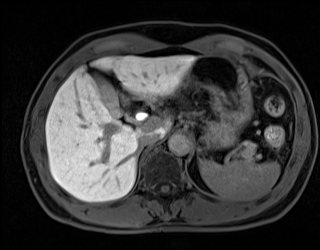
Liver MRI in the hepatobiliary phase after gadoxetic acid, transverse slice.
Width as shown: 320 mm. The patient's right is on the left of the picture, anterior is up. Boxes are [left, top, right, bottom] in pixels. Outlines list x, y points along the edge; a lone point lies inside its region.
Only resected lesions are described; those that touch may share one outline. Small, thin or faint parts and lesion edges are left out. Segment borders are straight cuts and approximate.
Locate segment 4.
[90, 56, 115, 73].
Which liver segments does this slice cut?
Segments 3, 4, 5 and 6.
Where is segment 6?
[46, 138, 138, 203].
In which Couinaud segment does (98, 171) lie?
Segment 6.
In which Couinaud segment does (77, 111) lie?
Segment 5.